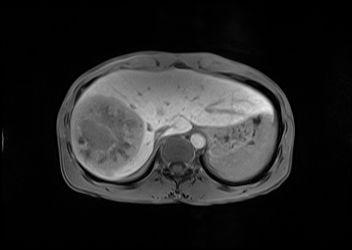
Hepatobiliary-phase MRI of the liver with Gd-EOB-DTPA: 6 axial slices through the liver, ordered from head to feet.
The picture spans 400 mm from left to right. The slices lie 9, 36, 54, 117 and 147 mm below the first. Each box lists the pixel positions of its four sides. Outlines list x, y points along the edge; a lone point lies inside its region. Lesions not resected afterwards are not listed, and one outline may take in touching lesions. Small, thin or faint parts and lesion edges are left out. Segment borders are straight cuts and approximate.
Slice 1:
Seen here: S1, S2, S4, S7 and S8. Lesion at left=73, top=94, right=142, bottom=173, in S7, longest diameter 93 mm here, darker than the surrounding parenchyma.
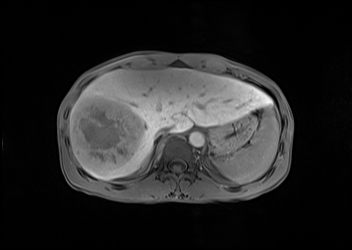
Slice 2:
Seen here: S1, S2, S4, S7 and S8. Lesion at left=70, top=97, right=143, bottom=169, located in S7, longest diameter 86 mm here, hypointense relative to the liver.
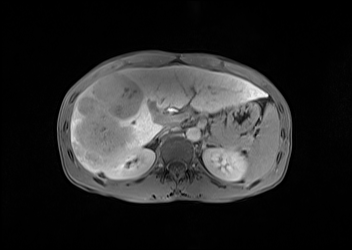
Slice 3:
Seen here: S3, S4, S5 and S6. Lesion at left=72, top=72, right=143, bottom=162, lying in S6, extending into S5, longest diameter 110 mm here, hypointense to the surrounding liver.
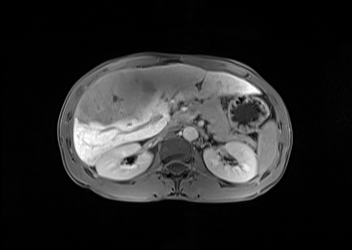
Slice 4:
Seen here: S3, S4, S5 and S6. Lesion at left=74, top=70, right=156, bottom=123, lying in S4, S5 and S6, measuring 99 mm on this slice, hypointense to the surrounding liver.
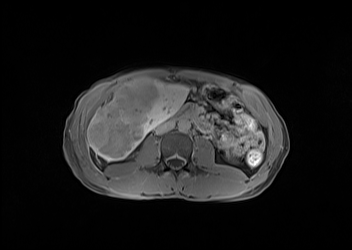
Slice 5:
Seen here: S4, S5 and S6. Lesion at left=88, top=78, right=161, bottom=157, in S4, S5 and S6, longest diameter 104 mm here.
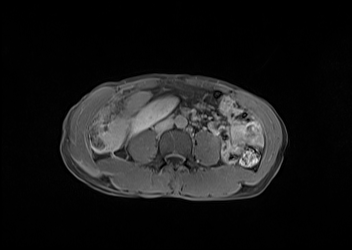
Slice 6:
Seen here: the liver.
Overall: lesion in S5, S6 and S7, up to 116 mm across; later resected.